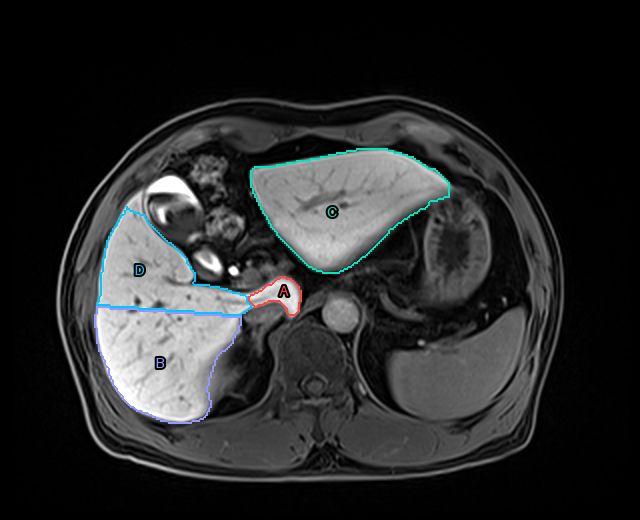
Gadoxetic acid (Gd-EOB-DTPA) enhanced liver MRI, hepatobiliary phase, axial image, with lettered outlines.
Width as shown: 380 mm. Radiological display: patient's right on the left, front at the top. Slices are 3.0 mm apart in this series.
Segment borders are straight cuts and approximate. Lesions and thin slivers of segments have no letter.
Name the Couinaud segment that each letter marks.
A: segment I
B: segment VI
C: segment III
D: segment V